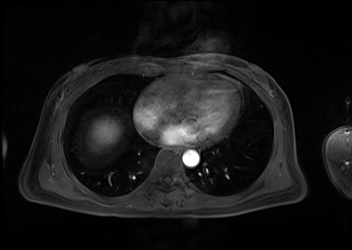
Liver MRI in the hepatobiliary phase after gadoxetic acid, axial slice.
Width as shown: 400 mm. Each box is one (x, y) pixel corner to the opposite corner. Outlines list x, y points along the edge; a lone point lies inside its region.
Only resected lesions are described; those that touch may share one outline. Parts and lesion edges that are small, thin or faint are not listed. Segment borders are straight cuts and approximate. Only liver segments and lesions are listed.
Segment VIII occupies (88, 119) to (120, 151).
No lesion that was later resected is cut by this slice.